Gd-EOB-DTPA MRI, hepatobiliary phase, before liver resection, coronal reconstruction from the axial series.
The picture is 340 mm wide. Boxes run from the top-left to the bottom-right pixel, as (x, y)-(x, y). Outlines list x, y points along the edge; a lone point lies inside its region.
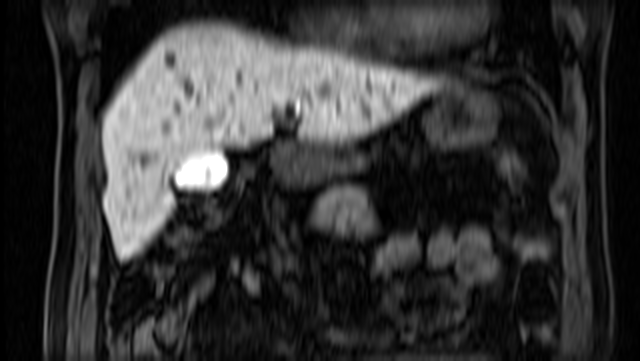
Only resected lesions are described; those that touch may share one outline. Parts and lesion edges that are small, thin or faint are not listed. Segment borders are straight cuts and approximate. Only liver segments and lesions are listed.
Couinaud segment II occupies outline (317, 45) (343, 56) (360, 56) (363, 62) (408, 68) (419, 79) (436, 79) (441, 94) (416, 101) (398, 118) (296, 117) (322, 77). Couinaud segment III occupies (294, 118)-(397, 146). Couinaud segment IV: (210, 23)-(321, 151). Couinaud segment V lies at (102, 158)-(177, 264). Couinaud segment VIII lies at (102, 23)-(211, 157).
This slice passes through no resected lesion.